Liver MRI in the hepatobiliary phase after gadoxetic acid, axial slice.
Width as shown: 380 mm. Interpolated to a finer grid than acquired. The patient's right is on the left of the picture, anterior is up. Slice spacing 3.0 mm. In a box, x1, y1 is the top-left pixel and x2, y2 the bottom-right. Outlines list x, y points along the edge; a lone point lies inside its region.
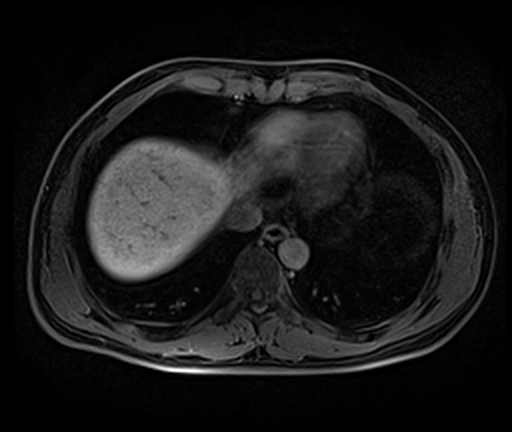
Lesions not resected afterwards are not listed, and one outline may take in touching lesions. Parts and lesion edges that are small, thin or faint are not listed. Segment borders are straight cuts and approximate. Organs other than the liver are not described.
{"segment II": "outline 204,158 214,164 225,164 238,176 241,176 245,180 245,187 242,187 229,200 229,203 225,207 222,205 220,194 214,185 214,180 210,175 210,170 208,169", "segment IV": "outline 140,140 165,140 199,154 209,170 223,211 217,217 212,217 209,213 168,197 108,167 118,152 128,144", "segment VII": "outline 192,240 197,240 197,243 177,263 159,273 137,279 118,277 108,271 100,261 104,258", "segment VIII": "outline 106,166 168,198 209,214 215,218 213,225 199,239 98,259 90,241 88,214 92,194"}
This slice passes through no resected lesion.